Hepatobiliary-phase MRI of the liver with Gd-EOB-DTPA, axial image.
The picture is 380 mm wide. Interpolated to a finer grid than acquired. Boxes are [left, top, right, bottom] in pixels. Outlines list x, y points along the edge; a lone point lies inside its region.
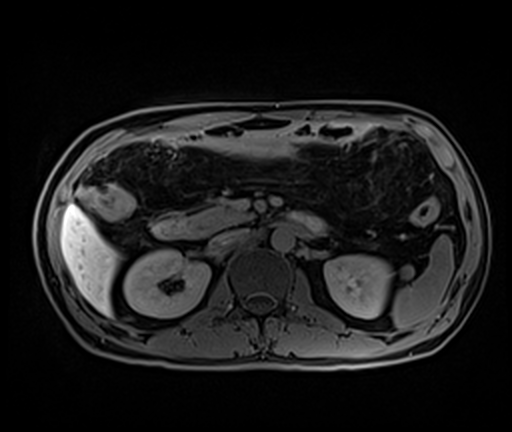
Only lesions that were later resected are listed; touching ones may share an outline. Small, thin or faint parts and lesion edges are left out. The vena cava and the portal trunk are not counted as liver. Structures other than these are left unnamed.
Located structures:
- Liver: outline 70,206 79,208 101,241 115,254 115,269 107,292 111,310 109,315 98,311 84,297 66,263 62,249 62,222
- Spleen: outline 440,236 447,236 453,246 453,275 435,307 423,319 400,327 394,321 394,304 398,296 404,290 409,290 426,271 430,265 432,246
- Right paraspinal muscle group (erector spinae): outline 250,320 257,324 257,339 249,342 255,350 251,355 238,355 237,351 233,357 174,355 148,345 156,334 191,336 228,322 239,332
- Left paraspinal muscle group (erector spinae): outline 270,322 323,328 335,332 338,338 365,336 381,340 385,347 373,353 359,355 278,355 274,351 274,342 268,341 266,337 266,326
This slice passes through no resected lesion.